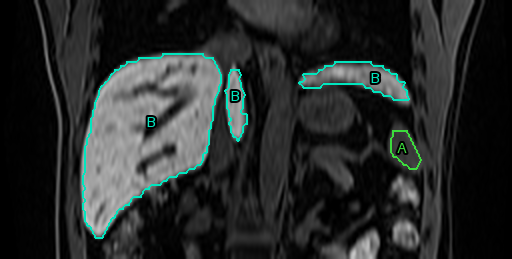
Liver MRI in the hepatobiliary phase after gadoxetic acid, coronal reconstruction from the axial series, with lettered outlines.
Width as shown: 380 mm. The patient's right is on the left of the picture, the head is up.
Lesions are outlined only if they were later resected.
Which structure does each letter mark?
A: spleen
B: liver